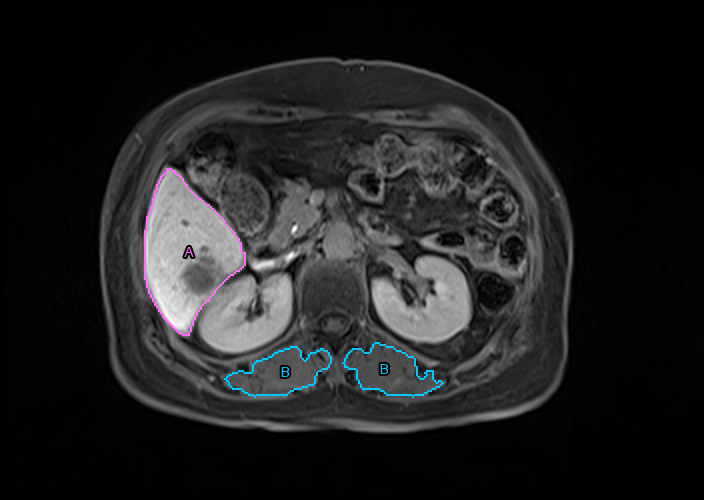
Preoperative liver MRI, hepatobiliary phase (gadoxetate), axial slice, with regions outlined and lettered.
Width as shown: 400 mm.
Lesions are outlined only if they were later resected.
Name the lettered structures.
A: liver
B: paraspinal muscle group (erector spinae)